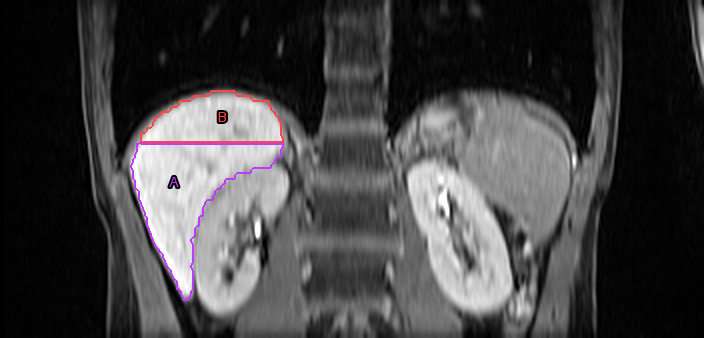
Gadoxetic acid (Gd-EOB-DTPA) enhanced liver MRI, hepatobiliary phase, coronal reformat, with lettered outlines.
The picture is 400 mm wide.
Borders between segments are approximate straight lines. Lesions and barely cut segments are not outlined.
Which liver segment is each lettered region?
A: Couinaud segment VI
B: Couinaud segment VII